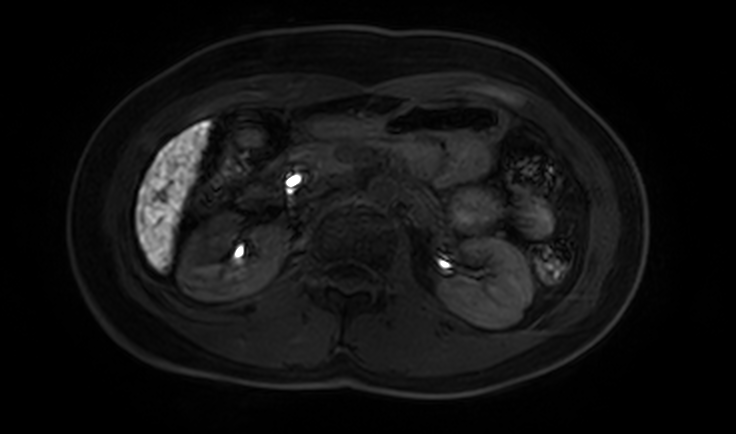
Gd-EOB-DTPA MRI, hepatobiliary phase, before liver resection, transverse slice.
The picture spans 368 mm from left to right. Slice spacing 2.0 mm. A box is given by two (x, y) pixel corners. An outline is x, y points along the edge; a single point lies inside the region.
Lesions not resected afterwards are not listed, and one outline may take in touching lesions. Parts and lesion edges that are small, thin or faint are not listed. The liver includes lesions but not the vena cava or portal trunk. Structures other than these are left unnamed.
The liver occupies outline (200, 124) (207, 124) (205, 149) (181, 217) (171, 232) (169, 271) (160, 275) (150, 265) (140, 239) (138, 188) (156, 156) (182, 132). The right paraspinal muscle group lies at outline (296, 282) (298, 294) (307, 294) (316, 308) (339, 318) (341, 335) (335, 338) (327, 359) (317, 363) (250, 361) (202, 341) (194, 331) (194, 326) (212, 330) (235, 328) (271, 308). The left paraspinal muscle group is seen at (350, 302)-(499, 369).
This slice passes through no resected lesion.